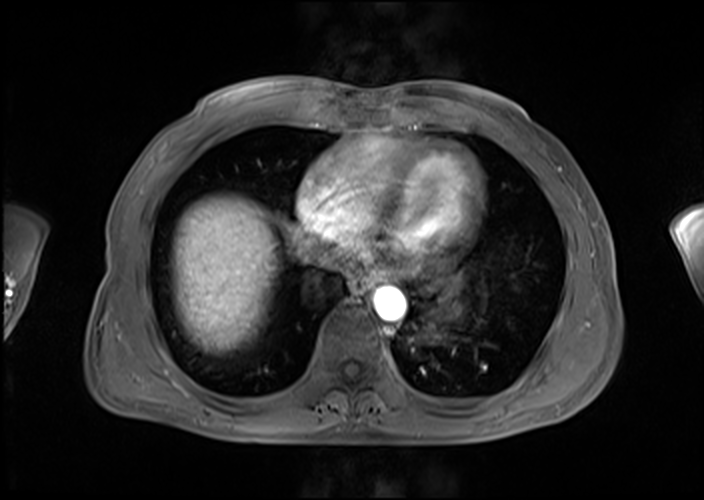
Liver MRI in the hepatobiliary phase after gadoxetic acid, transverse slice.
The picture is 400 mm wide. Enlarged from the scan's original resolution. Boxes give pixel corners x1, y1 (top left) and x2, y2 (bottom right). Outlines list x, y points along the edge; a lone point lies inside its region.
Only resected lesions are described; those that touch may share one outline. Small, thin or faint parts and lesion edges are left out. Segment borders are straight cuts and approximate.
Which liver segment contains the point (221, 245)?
Segment VIII.
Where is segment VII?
Outline 268,274 269,285 261,311 245,337 227,347 208,345 196,337 186,321 184,306.
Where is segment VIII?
Outline 210,200 231,200 261,218 271,242 271,269 267,275 182,307 176,267 180,226 190,210.
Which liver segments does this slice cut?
Segments VII and VIII.